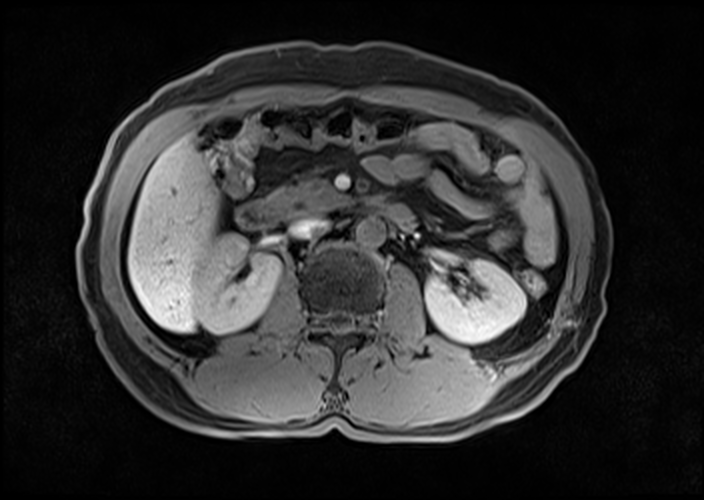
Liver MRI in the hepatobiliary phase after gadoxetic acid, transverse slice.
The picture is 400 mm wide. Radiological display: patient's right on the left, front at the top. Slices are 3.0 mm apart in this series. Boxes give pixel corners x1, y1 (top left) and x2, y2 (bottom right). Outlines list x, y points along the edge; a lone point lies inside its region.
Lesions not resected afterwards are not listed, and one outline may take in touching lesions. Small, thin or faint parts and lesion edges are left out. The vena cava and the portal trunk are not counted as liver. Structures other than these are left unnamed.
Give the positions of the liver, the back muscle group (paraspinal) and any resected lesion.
Liver: x1=128 y1=130 x2=215 y2=331. The right back muscle group (paraspinal) is seen at x1=194 y1=346 x2=331 y2=417. The left back muscle group (paraspinal) lies at x1=340 y1=346 x2=487 y2=423.